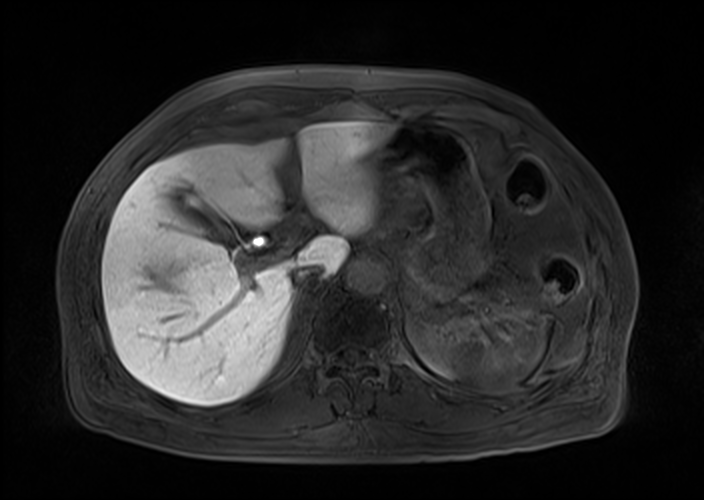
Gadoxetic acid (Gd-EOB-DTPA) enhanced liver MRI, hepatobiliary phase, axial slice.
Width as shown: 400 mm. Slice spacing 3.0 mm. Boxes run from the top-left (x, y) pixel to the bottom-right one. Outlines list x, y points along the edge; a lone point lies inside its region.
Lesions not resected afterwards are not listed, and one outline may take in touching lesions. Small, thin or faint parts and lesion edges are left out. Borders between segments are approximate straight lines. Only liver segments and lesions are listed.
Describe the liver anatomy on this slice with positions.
Segment I (caudate lobe): (328, 251). Segment III (left lateral section, inferior) lies at (340, 191). Segment IV (left medial section) lies at (240, 180). Segment V (right anterior section, inferior) is seen at (154, 262). Segment VI (right posterior section, inferior) lies at (212, 353). Lesion: (144, 260) to (179, 289), in segment V, 21 mm across on this slice, darker than the surrounding parenchyma.